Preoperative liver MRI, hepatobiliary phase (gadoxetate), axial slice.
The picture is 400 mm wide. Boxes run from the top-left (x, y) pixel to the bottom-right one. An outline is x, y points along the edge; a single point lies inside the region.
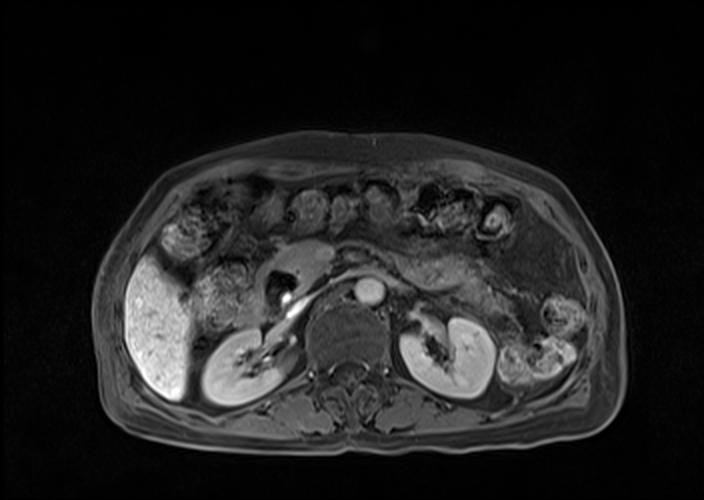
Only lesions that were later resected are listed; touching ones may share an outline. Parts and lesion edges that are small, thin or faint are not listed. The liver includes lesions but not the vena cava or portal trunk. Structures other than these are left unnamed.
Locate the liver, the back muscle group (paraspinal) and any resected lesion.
Liver: (124, 256) to (189, 399). The right back muscle group (paraspinal) is seen at (230, 396) to (341, 437). The left back muscle group (paraspinal) occupies (360, 394) to (481, 433).